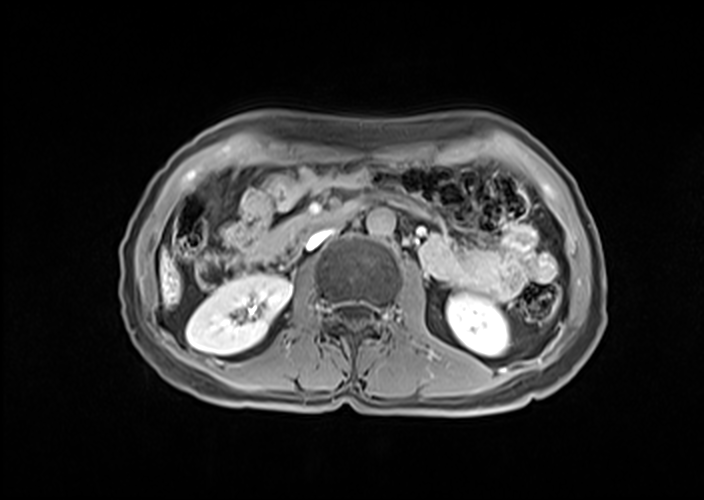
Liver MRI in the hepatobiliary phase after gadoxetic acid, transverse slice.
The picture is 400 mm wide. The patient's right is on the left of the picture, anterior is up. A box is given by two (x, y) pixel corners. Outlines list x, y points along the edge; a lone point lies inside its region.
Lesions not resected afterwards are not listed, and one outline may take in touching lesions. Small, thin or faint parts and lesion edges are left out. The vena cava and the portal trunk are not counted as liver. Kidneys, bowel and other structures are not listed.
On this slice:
- Liver: (160, 248)-(181, 305)
- Right paraspinal muscle group: (226, 340)-(347, 393)
- Left paraspinal muscle group: (358, 346)-(491, 397)
No resected lesion lies on this slice.